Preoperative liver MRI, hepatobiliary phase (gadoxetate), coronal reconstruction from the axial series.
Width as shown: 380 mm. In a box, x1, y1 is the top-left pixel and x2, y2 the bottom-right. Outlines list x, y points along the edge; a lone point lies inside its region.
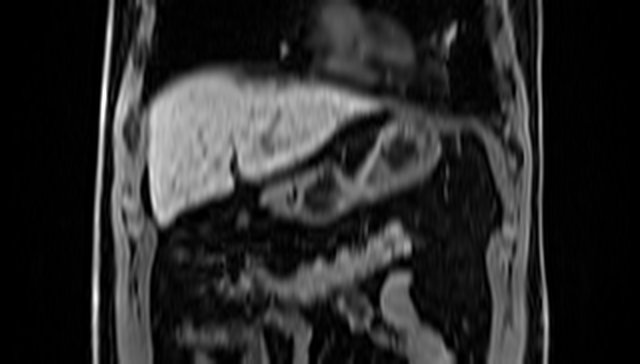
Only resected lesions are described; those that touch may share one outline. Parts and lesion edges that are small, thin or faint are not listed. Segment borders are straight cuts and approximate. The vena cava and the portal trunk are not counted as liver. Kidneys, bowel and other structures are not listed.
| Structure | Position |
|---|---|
| liver | outline 197,71 226,71 235,81 250,81 253,86 336,86 355,96 370,96 379,104 376,110 343,120 308,156 268,176 243,176 238,158 233,156 229,163 233,178 230,191 189,201 171,221 158,221 150,195 152,102 167,86 |
No lesion that was later resected is cut by this slice.